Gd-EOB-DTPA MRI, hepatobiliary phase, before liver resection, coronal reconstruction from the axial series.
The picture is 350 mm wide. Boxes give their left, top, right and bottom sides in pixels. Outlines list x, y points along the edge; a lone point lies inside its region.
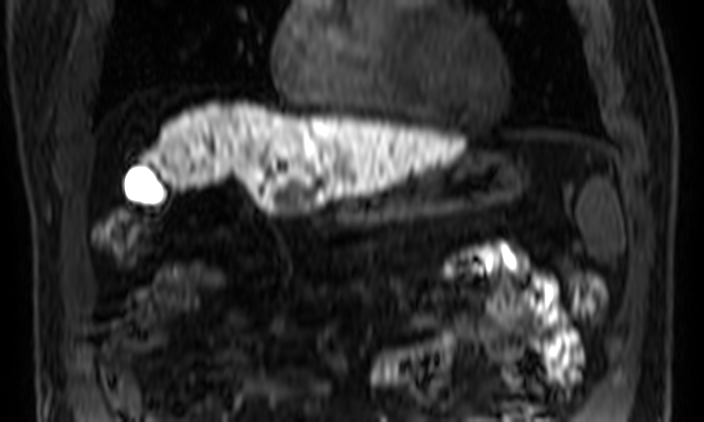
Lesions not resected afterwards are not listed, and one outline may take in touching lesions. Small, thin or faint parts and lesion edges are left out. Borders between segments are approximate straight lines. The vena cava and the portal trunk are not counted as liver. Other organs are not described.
{"liver": "left=136, top=104, right=465, bottom=216", "spleen": "left=578, top=177, right=623, bottom=256", "liver lesion": "left=274, top=177, right=317, bottom=216; in segment 3; longest diameter 22 mm here; hypointense relative to the liver"}